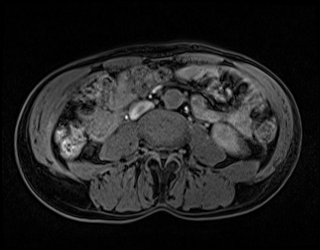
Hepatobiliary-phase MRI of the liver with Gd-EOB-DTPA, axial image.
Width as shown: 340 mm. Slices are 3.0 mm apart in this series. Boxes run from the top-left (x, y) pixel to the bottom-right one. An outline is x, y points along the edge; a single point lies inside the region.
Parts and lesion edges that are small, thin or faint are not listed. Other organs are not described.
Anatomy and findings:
- Right back muscle group (paraspinal): outline 141,174 152,190 153,202 144,209 117,211 105,208 97,205 90,195 92,181 100,185 119,184 137,193 138,177
- Left back muscle group (paraspinal): outline 208,175 219,176 233,183 233,197 226,205 204,207 200,204 185,209 182,205 175,207 171,204 175,200 171,194 175,183 185,180 185,196 192,184